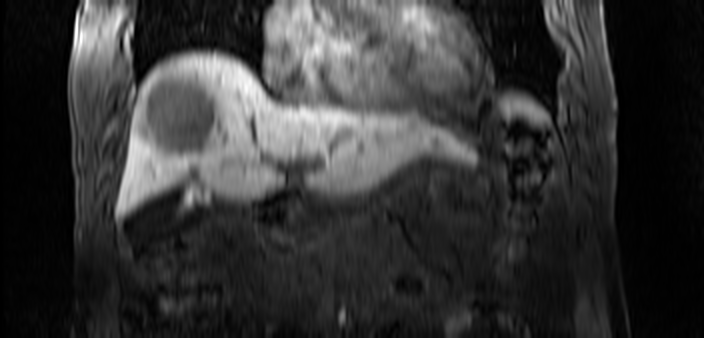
Gadoxetic acid (Gd-EOB-DTPA) enhanced liver MRI, hepatobiliary phase, coronal reconstruction from the axial series.
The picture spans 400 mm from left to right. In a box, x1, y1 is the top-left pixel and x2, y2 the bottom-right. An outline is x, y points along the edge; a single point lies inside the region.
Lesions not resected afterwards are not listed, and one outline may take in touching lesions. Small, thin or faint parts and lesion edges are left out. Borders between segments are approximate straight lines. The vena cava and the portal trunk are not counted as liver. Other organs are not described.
The liver occupies outline 188,48 230,53 246,63 273,106 394,111 397,116 418,111 424,121 465,143 475,157 434,157 432,152 409,157 363,194 318,194 308,188 308,175 322,169 324,159 287,157 279,165 283,183 256,200 225,200 206,184 171,184 120,215 118,196 142,80 169,53. The liver lesion occupies outline 157,74 192,74 215,101 219,125 213,133 211,146 204,152 159,152 142,135 142,122 138,117 146,104 150,85 158,83, lying in S8, 52 mm across on this slice, darker than the surrounding parenchyma.